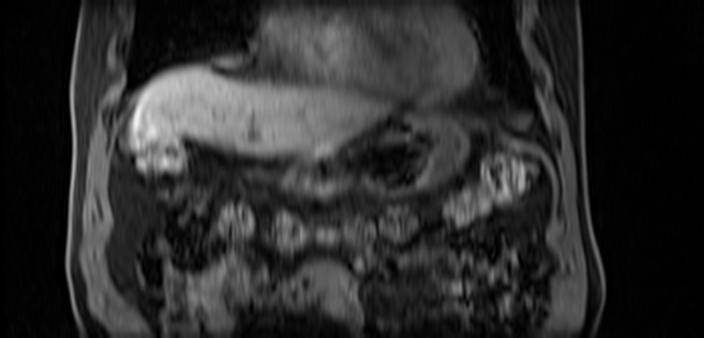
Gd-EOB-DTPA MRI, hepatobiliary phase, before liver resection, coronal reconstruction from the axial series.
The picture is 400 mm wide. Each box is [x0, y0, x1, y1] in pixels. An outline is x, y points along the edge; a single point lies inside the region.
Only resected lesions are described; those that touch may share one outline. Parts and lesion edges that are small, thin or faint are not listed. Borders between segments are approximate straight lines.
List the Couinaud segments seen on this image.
S2 and S4.
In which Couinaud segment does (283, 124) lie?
S2.